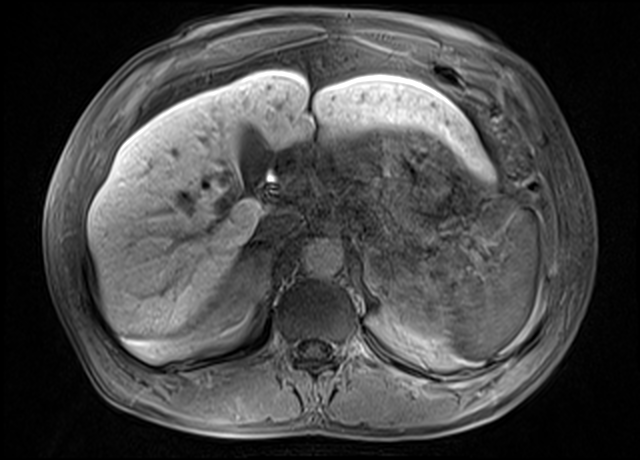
Gd-EOB-DTPA MRI, hepatobiliary phase, before liver resection, axial slice.
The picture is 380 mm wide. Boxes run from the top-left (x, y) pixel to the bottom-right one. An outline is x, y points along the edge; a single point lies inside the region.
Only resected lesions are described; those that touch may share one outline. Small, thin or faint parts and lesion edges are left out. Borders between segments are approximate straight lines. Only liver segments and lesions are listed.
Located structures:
- S3: (359, 104)
- S4: (274, 102)
- S5: (189, 152)
- S6: (158, 257)
No lesion that was later resected is cut by this slice.